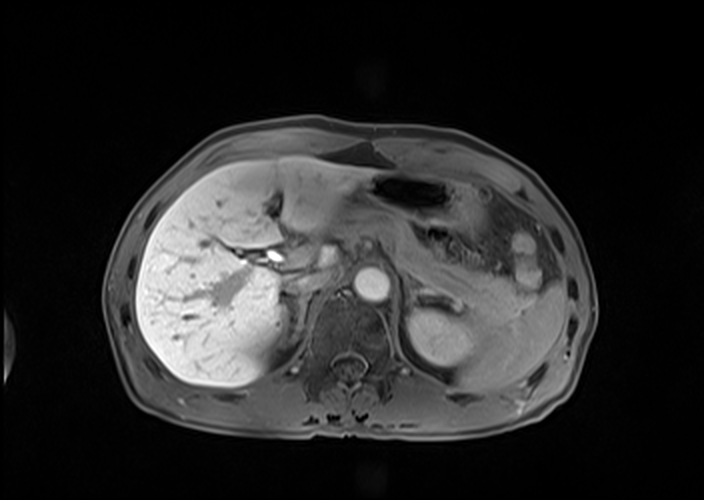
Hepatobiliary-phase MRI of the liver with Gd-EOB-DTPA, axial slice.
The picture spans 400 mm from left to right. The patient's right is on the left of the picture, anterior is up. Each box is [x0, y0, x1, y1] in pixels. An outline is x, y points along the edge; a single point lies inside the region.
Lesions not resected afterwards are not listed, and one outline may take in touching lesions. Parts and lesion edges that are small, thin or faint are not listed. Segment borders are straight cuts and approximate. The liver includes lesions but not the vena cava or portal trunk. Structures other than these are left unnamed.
On this slice:
- Liver: outline 248,160 277,160 275,193 265,200 263,211 277,224 281,241 267,247 231,249 244,264 265,268 277,276 275,331 259,352 257,359 261,371 251,383 241,387 196,385 176,377 146,341 136,315 138,276 150,236 182,192 224,164 and outline 294,154 340,166 369,168 375,173 350,189 321,225 311,233 304,233 288,227 280,219 284,211 284,176 280,160 282,156
- Spleen: outline 554,286 565,299 561,300 557,333 553,334 547,351 525,373 502,383 501,387 482,389 464,385 462,378 482,355 490,334 509,332
This slice passes through no resected lesion.